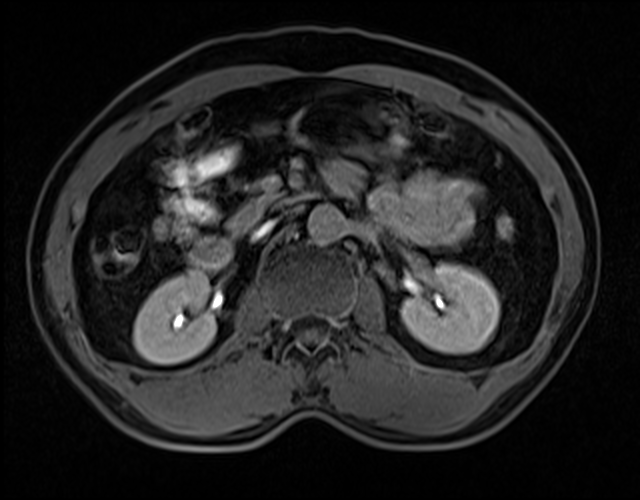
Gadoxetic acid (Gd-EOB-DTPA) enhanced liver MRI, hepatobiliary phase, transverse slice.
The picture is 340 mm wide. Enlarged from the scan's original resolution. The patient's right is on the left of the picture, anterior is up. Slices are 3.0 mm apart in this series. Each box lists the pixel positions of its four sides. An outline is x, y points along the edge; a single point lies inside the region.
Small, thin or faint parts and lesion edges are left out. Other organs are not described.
Findings:
- Right paraspinal muscle group (erector spinae): outline (250, 352) (257, 352) (262, 360) (276, 366) (293, 360) (307, 370) (307, 391) (299, 385) (293, 388) (291, 409) (281, 415) (266, 413) (257, 423) (227, 431) (188, 433) (156, 415) (138, 393) (138, 386) (144, 380) (223, 370)
- Left paraspinal muscle group (erector spinae): outline (354, 352) (375, 356) (402, 372) (411, 372) (416, 378) (463, 378) (477, 388) (479, 403) (465, 419) (429, 431) (400, 431) (377, 417) (340, 411) (330, 399) (330, 388) (322, 387) (320, 368) (328, 358) (347, 368) (348, 358)